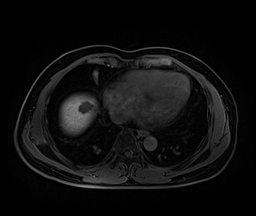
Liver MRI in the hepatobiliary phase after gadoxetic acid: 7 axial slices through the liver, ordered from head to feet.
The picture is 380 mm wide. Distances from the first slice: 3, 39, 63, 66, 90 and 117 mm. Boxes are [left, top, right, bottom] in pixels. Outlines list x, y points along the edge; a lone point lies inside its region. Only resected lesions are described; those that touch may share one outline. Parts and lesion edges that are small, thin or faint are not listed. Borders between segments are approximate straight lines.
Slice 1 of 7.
Seen here: S4, S7 and S8. Lesion 2 at [78, 102, 93, 113], lying in S8 with extension into S4, 25 mm across on this slice, darker than the surrounding parenchyma.
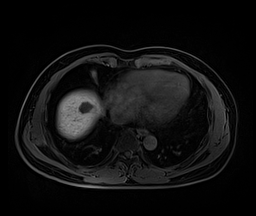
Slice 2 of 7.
Seen here: S4, S7 and S8. Lesion 2 at [79, 103, 92, 113], lying in S8, extending into S4, measuring 21 mm on this slice, darker than the surrounding parenchyma.
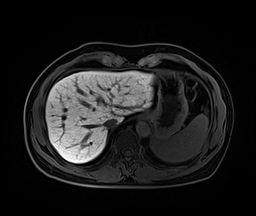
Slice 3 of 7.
Seen here: S1, S2, S4, S7 and S8.
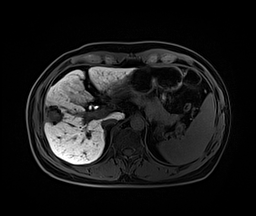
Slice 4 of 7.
Seen here: S1, S3, S4, S5 and S6. Lesion 1 at [43, 105, 63, 126], in S5, measuring 34 mm on this slice, hypointense to the surrounding liver.
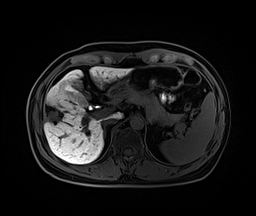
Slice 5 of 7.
Seen here: S1, S3, S4, S5 and S6. Lesion 1 at [44, 104, 63, 126], in S5, 38 mm across on this slice, hypointense relative to the liver.
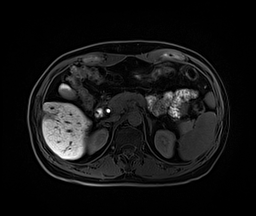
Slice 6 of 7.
Seen here: S5 and S6. Lesion 1 at [46, 113, 55, 118], lying in S5, measuring 15 mm on this slice, hypointense relative to the liver.
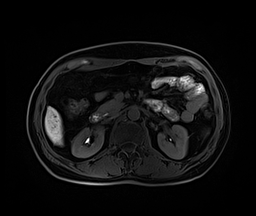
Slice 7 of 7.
Seen here: the liver.
Impression: lesion 1 in S5, up to 38 mm across; lesion 2 in S8, extending into S4, up to 25 mm across; later resected.